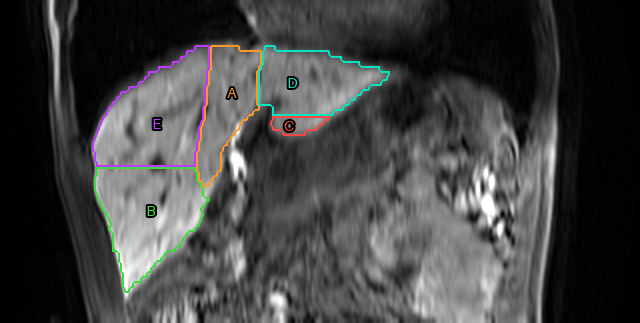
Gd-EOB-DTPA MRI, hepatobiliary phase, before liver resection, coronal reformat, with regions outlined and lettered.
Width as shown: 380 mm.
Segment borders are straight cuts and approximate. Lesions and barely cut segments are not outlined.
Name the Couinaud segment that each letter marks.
A: segment IV
B: segment V
C: segment III
D: segment II
E: segment VIII